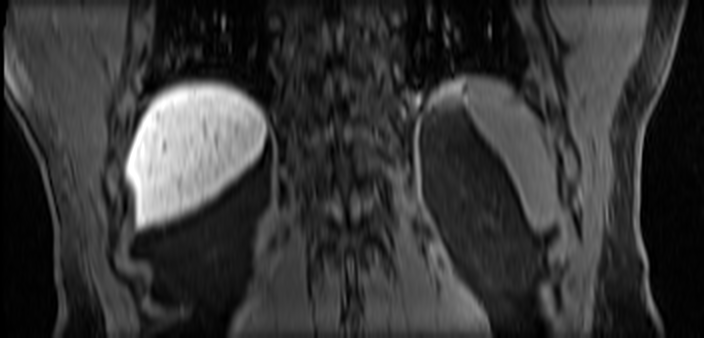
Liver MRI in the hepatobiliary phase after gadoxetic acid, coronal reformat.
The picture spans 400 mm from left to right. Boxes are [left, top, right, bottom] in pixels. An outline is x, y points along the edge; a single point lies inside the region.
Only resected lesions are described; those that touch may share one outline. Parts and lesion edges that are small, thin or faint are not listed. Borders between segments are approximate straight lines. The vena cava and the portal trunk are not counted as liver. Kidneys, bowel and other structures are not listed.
The liver is seen at outline 205,79 209,85 231,85 233,90 242,90 263,112 267,135 261,157 223,189 216,200 205,200 203,209 195,210 192,216 135,231 128,159 138,122 146,107 166,95 174,85 202,85. The spleen lies at outline 473,79 488,79 491,85 503,85 531,117 551,175 551,209 544,226 539,226 530,215 504,159 498,157 466,109 466,91.